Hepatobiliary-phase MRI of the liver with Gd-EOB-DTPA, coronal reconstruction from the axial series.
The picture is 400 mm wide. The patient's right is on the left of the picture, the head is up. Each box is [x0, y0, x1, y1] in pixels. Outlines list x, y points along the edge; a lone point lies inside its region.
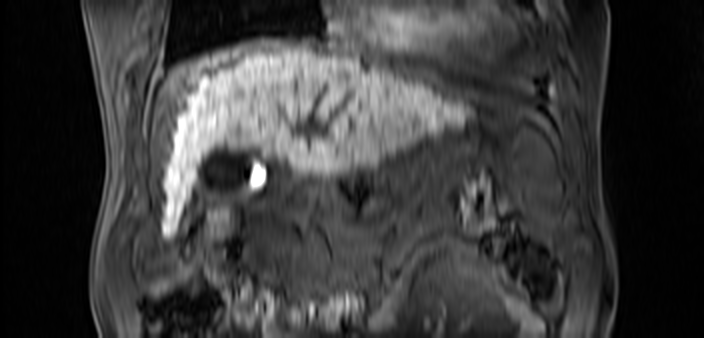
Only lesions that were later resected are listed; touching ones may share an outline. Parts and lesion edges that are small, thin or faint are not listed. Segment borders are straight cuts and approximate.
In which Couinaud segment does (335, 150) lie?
Segment 3.
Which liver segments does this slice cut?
Segments 2, 3, 4 and 5.
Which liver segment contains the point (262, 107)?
Segment 4.